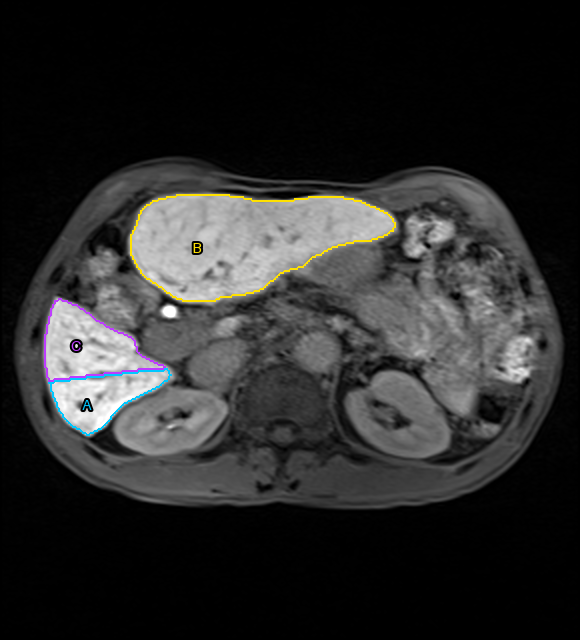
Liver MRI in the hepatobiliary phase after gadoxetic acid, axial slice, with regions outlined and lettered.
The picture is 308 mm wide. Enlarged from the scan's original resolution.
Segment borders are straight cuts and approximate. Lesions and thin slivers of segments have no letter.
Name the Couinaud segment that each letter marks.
A: segment 6
B: segment 3
C: segment 5